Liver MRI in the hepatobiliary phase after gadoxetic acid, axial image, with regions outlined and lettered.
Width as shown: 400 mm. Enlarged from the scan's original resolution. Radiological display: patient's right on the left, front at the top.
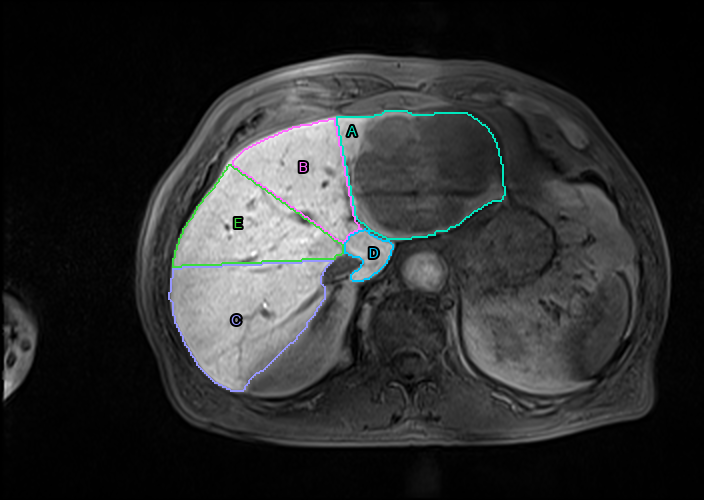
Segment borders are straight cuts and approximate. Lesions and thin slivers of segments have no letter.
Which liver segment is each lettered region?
A: segment II
B: segment IV
C: segment VII
D: segment I
E: segment VIII